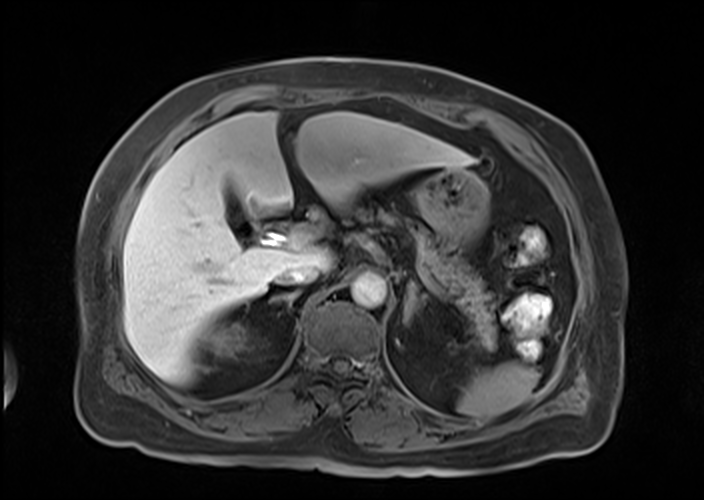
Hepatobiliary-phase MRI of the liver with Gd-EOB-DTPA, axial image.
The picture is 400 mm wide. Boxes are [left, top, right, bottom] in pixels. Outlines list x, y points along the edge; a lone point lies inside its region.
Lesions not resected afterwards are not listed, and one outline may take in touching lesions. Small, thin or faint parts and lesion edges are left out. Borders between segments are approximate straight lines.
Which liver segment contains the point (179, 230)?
Segment V.
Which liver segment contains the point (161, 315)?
Segment VI.
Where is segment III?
Outline 324,112 355,112 393,122 443,140 479,161 463,167 414,169 381,183 364,185 343,201 330,201 322,197 298,163 298,128 304,120.
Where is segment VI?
Outline 124,278 273,279 267,284 265,293 246,297 243,307 220,309 197,330 189,346 191,379 187,385 170,385 148,369 126,337.
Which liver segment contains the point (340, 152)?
Segment III.
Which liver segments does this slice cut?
Segments I, III, IV, V and VI.